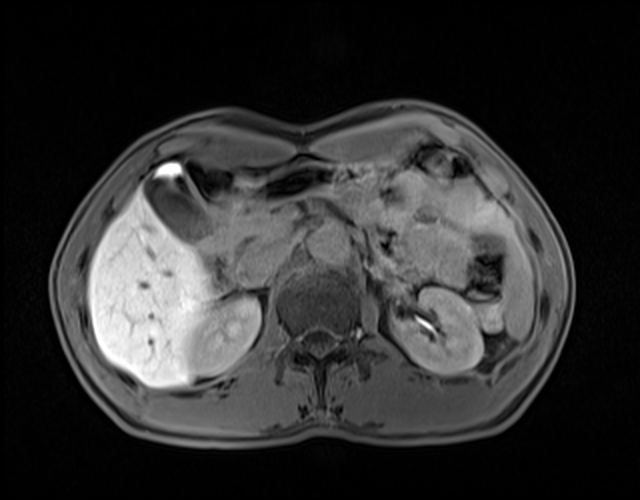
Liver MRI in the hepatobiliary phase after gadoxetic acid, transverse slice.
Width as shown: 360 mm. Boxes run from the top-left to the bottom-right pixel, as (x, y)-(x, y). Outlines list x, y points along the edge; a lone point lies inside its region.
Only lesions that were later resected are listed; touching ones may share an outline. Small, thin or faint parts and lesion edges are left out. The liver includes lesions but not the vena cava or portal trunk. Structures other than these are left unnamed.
The liver lies at (86, 186)-(221, 389). The right paraspinal muscle group (erector spinae) lies at (148, 370)-(317, 433). The left paraspinal muscle group (erector spinae) occupies (328, 364)-(489, 429).
No resected lesion lies on this slice.